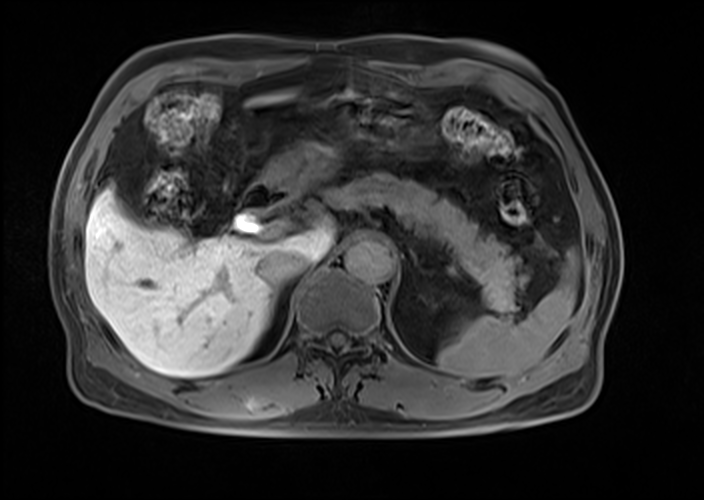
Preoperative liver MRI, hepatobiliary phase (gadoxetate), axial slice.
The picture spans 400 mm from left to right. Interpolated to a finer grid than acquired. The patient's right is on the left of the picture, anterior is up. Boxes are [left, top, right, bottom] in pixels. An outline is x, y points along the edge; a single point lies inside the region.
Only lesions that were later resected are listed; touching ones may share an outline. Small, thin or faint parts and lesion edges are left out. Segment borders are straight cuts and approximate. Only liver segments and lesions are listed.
S1 occupies outline 318,226 331,226 333,228 333,245 329,246 329,251 319,261 308,261 297,253 284,251 278,247 284,240 300,232 309,232. S5 lies at outline 104,186 113,186 125,215 142,228 177,232 188,244 204,238 235,238 246,244 265,246 265,255 257,264 257,277 265,287 117,309 94,307 86,287 84,228 88,212. S6 occupies outline 266,286 275,294 269,327 243,359 229,366 229,371 209,377 170,377 154,373 126,349 100,315 104,308 117,310.
No lesion that was later resected is cut by this slice.